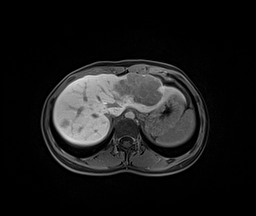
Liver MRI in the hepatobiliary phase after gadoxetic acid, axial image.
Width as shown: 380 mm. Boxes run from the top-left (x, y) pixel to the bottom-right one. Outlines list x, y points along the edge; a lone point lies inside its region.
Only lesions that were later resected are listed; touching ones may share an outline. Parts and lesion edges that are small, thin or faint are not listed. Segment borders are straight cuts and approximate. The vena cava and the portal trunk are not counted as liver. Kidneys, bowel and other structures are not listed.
{"liver": "outline 131,73 151,75 158,79 163,86 174,88 178,93 171,94 151,109 140,110 134,106 127,105 118,115 108,111 105,116 109,125 106,134 90,144 71,142 59,132 54,123 54,106 59,95 69,84 88,75 113,74 121,77", "spleen": "outline 188,109 190,109 194,112 194,123 192,133 185,140 178,144 162,145 158,143 156,141 158,137 162,136 165,133 171,130 183,117", "lesion 1": "outline 65,119 67,119 68,120 68,124 65,127 63,127 63,126 62,125 62,123 63,122 63,121; lying in S7; 14 mm across on this slice; hypointense relative to the liver", "lesion 2": "outline 129,74 151,75 158,79 160,81 162,89 162,95 159,101 152,105 146,105 132,100 128,95 120,94 115,89 115,84 118,79; in S2; longest diameter 73 mm here; darker than the surrounding parenchyma"}